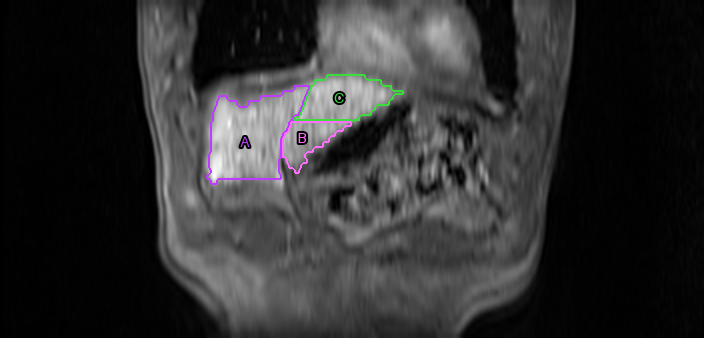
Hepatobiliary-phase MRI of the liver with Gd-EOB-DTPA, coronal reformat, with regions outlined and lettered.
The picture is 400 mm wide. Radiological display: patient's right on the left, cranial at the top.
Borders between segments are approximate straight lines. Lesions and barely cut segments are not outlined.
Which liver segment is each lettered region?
A: segment IV
B: segment III
C: segment II